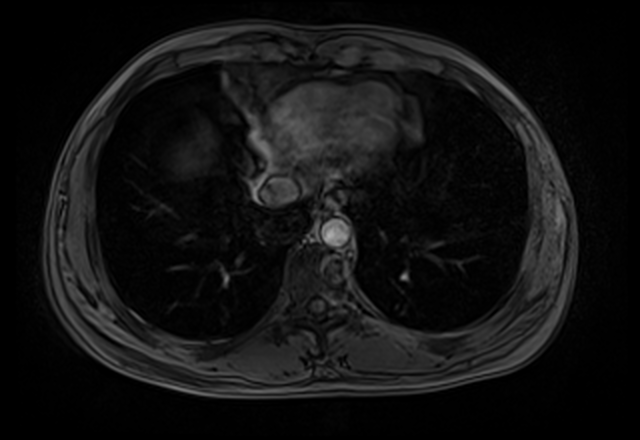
Hepatobiliary-phase MRI of the liver with Gd-EOB-DTPA, axial slice.
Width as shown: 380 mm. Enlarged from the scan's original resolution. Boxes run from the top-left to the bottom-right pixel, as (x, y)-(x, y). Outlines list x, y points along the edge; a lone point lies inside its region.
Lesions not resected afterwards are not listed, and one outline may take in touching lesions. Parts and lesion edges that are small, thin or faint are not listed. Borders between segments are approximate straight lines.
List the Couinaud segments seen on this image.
Segment VIII.
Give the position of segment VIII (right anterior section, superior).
(193, 156).
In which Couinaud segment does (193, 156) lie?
Segment VIII (right anterior section, superior).